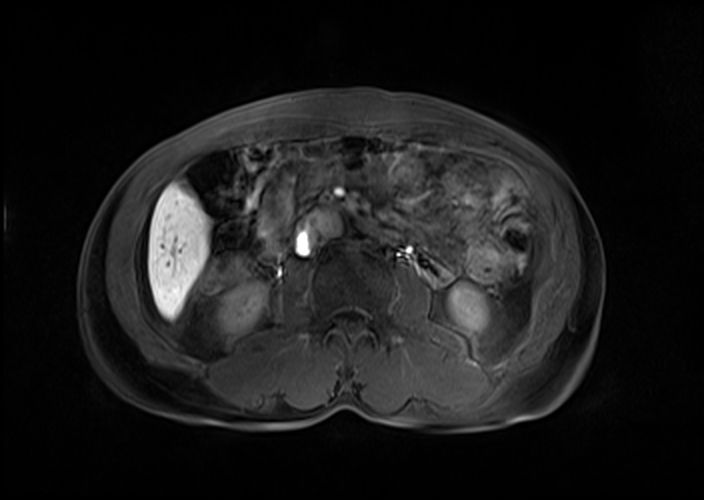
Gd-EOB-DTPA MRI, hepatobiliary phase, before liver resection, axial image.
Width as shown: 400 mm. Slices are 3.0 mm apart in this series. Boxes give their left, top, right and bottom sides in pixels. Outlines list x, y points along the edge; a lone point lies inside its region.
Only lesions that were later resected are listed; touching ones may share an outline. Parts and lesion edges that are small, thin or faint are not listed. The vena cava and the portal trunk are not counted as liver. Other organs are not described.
On this slice:
- Liver: outline (172, 182) (193, 198) (209, 218) (209, 245) (203, 269) (191, 284) (179, 315) (164, 317) (150, 285) (148, 246) (158, 198)
- Right paraspinal musculature: outline (314, 338) (333, 340) (337, 367) (329, 389) (305, 407) (286, 405) (277, 391) (260, 395) (255, 407) (242, 407) (224, 399) (208, 381) (208, 370) (218, 360) (245, 358) (278, 340) (307, 350)
- Left paraspinal musculature: outline (400, 340) (429, 344) (444, 360) (477, 364) (485, 376) (485, 391) (475, 401) (457, 407) (436, 407) (419, 395) (410, 395) (393, 409) (368, 405) (362, 399) (362, 386) (348, 375) (348, 358) (362, 348) (389, 354) (390, 344)